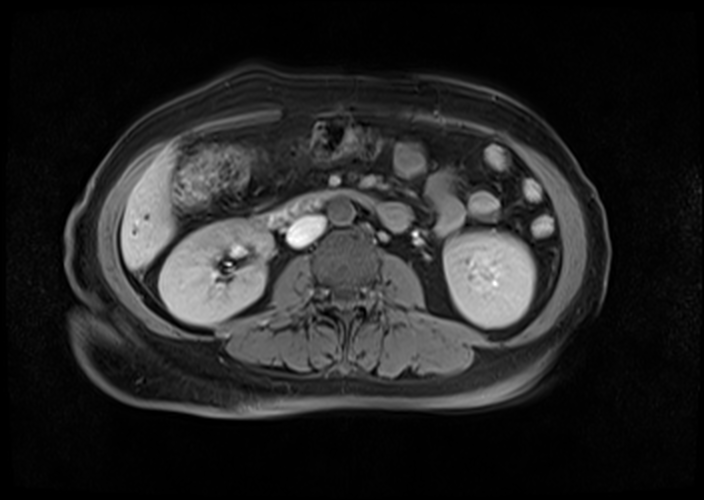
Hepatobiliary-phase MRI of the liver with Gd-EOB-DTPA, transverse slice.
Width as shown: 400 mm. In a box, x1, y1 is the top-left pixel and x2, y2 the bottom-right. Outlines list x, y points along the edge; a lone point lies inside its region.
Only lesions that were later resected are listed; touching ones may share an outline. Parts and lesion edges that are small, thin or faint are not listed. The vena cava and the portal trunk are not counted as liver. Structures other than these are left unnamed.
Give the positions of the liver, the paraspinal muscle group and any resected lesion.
The liver is seen at x1=122 y1=140 x2=175 y2=269. Right paraspinal muscle group: x1=226 y1=326 x2=335 y2=371. The left paraspinal muscle group occupies x1=352 y1=326 x2=469 y2=377.
No resected lesion lies on this slice.